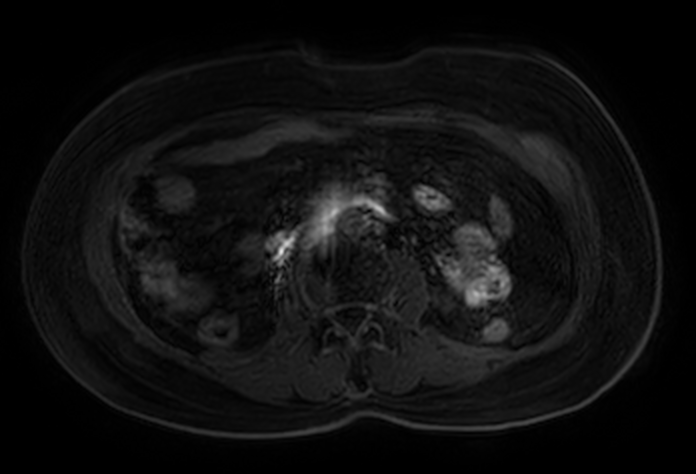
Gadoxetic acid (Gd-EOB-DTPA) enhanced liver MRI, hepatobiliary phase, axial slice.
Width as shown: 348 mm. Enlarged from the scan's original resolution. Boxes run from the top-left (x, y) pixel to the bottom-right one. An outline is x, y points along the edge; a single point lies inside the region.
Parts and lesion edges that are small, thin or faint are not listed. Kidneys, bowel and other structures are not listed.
Located structures:
- Right paraspinal musculature: (224, 342) to (343, 403)
- Left paraspinal musculature: (372, 332) to (483, 393)